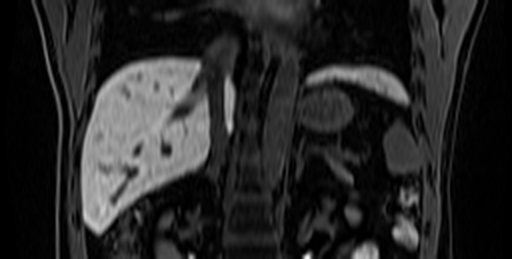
Hepatobiliary-phase MRI of the liver with Gd-EOB-DTPA, coronal reformatted image.
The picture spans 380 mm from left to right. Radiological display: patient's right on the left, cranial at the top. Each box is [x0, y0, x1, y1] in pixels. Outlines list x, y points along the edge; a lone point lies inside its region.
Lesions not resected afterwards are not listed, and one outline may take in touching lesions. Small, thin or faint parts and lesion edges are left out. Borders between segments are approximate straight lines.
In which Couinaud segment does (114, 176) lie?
Segment VI.
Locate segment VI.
Outline 85,145 159,146 163,154 170,154 172,146 207,146 207,152 196,169 135,197 131,205 109,219 99,238 84,221.
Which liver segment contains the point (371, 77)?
Segment II.
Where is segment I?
[222, 74, 235, 136].
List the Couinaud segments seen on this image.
Segments I, II, VI and VII.
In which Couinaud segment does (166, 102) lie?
Segment VII.